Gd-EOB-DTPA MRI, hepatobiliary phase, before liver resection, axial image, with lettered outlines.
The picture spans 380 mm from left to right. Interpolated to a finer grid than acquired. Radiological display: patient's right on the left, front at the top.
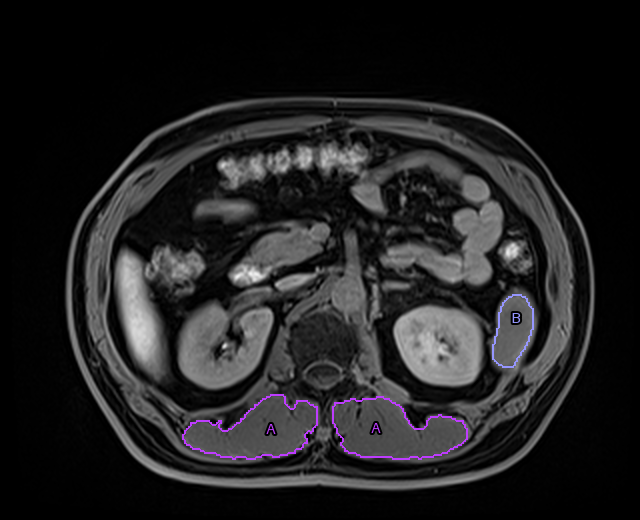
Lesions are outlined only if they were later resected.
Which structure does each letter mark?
A: paraspinal muscle group (erector spinae)
B: spleen